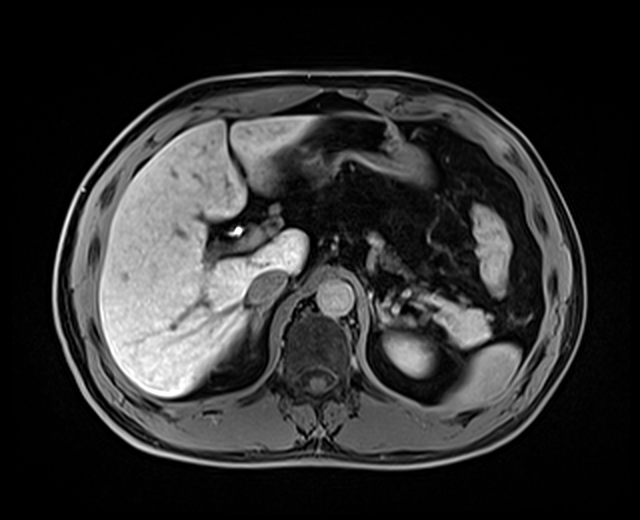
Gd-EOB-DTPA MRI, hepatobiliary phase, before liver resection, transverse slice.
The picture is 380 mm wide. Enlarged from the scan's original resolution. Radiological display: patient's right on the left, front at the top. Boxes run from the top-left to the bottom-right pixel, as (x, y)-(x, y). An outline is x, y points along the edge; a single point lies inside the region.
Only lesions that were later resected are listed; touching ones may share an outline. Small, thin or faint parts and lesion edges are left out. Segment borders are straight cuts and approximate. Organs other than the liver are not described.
Segment I occupies outline (286, 230) (299, 230) (307, 238) (307, 249) (301, 267) (295, 273) (281, 269) (254, 273) (250, 261) (252, 256). Segment III occupies outline (274, 116) (313, 116) (315, 119) (303, 135) (282, 145) (269, 156) (267, 181) (263, 185) (254, 185) (232, 145) (230, 130) (236, 122). Segment IV lies at outline (214, 120) (225, 124) (229, 159) (245, 188) (243, 207) (229, 217) (208, 215) (144, 169) (174, 138) (190, 128). Segment V is seen at outline (142, 168) (209, 216) (203, 220) (203, 257) (206, 260) (216, 264) (234, 258) (251, 262) (255, 277) (243, 293) (100, 317) (100, 282) (110, 226) (126, 188). Segment VI occupies outline (244, 292) (239, 302) (243, 310) (243, 325) (201, 377) (179, 395) (158, 395) (140, 387) (120, 369) (106, 341) (102, 327) (104, 318).
This slice passes through no resected lesion.